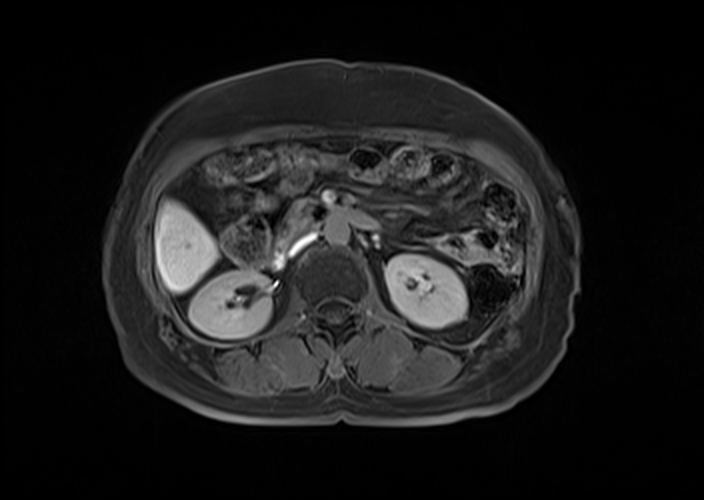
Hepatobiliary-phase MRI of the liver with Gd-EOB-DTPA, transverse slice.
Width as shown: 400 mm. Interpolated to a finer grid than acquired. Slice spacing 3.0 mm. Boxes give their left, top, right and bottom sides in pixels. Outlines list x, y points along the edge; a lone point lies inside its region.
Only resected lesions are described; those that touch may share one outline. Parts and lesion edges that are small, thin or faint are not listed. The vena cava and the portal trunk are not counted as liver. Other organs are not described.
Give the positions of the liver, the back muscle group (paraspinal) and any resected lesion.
Liver: left=156, top=198, right=219, bottom=295. Right back muscle group (paraspinal): left=218, top=336, right=331, bottom=393. The left back muscle group (paraspinal) is seen at left=344, top=332, right=459, bottom=389.
No lesion that was later resected is cut by this slice.